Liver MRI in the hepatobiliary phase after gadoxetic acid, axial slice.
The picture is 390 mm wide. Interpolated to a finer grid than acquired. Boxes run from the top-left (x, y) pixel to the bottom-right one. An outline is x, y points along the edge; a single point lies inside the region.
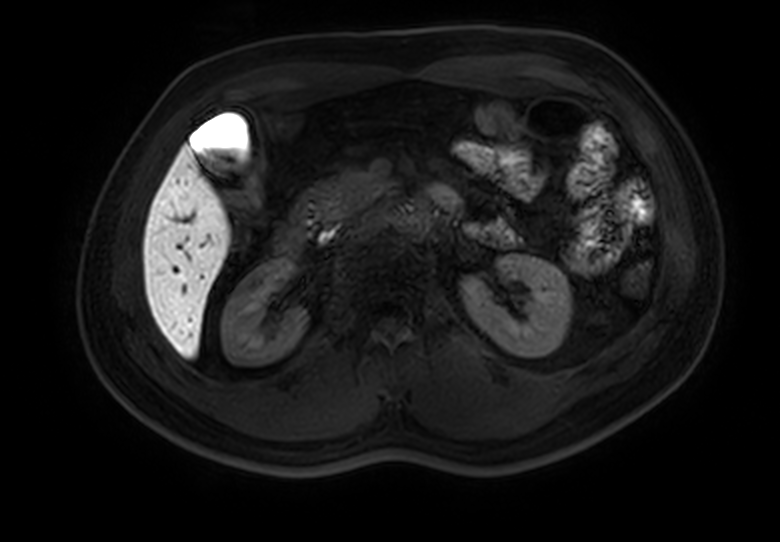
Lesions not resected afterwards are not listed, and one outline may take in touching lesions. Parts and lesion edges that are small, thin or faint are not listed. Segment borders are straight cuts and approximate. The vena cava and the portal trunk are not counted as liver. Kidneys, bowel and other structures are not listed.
The liver lies at outline 182,148 189,148 199,175 209,182 227,226 219,273 207,296 199,345 191,359 182,357 158,329 158,320 152,317 144,297 142,273 142,236 150,202 160,178. The right paraspinal muscle group (erector spinae) lies at outline 336,356 347,356 360,368 366,364 385,364 391,370 391,389 381,402 381,413 369,423 329,435 290,437 250,431 220,413 220,404 254,390 295,388. The left paraspinal muscle group (erector spinae) lies at outline 450,342 467,344 502,390 511,390 516,384 553,386 563,394 561,405 547,419 515,437 456,437 444,433 420,415 420,406 402,383 402,368 414,358 427,360.